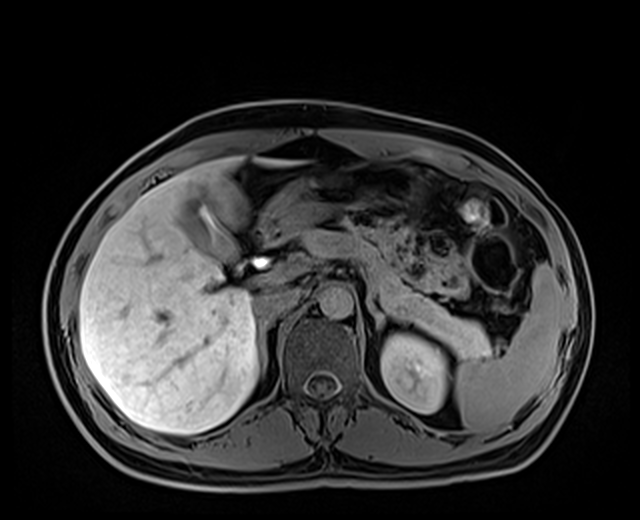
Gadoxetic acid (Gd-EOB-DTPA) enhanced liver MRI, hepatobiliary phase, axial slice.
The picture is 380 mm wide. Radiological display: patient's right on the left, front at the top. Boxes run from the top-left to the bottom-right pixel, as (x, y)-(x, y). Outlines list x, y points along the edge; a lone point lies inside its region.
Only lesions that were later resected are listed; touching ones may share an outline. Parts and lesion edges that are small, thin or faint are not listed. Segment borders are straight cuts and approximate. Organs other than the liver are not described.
Couinaud segment IV: outline (222, 158) (237, 158) (235, 167) (229, 172) (229, 181) (239, 198) (233, 217) (222, 215) (205, 191) (192, 195) (177, 212) (177, 219) (142, 197) (194, 166). Couinaud segment V lies at outline (138, 198) (177, 220) (191, 245) (219, 268) (223, 285) (247, 294) (249, 309) (80, 333) (80, 294) (88, 268) (106, 232). Couinaud segment VI: outline (242, 310) (251, 310) (253, 316) (255, 383) (227, 419) (203, 431) (160, 431) (134, 421) (102, 387) (82, 351) (80, 334).